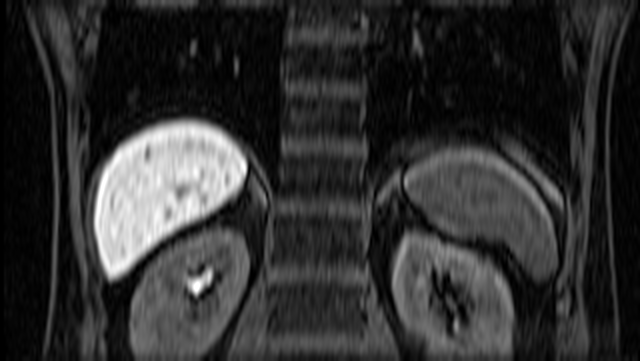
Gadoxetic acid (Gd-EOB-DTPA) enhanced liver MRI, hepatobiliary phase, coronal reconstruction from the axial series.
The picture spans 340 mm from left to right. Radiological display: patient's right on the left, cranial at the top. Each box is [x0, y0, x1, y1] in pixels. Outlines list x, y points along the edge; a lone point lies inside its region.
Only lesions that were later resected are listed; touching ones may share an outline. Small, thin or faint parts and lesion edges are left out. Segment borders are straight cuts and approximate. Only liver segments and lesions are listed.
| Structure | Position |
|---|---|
| segment 6 | outline 109,158 246,158 249,173 247,179 241,181 241,190 231,196 218,213 187,225 168,242 160,242 145,258 139,258 133,269 118,281 109,281 100,263 94,235 100,170 |
| segment 7 | outline 159,118 210,118 213,124 228,130 235,141 243,142 245,157 112,157 129,135 144,130 147,124 156,124 |